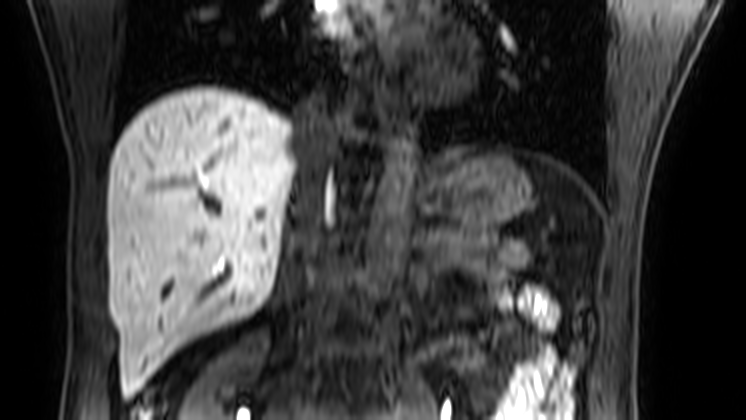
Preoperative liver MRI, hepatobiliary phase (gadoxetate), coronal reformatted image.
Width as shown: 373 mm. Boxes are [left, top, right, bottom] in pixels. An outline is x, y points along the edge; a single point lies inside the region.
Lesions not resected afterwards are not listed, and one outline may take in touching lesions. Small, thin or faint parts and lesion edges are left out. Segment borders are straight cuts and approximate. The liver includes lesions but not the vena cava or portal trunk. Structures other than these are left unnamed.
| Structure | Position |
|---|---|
| liver | [108, 84, 297, 399] and [324, 172, 335, 227] |
No lesion that was later resected is cut by this slice.